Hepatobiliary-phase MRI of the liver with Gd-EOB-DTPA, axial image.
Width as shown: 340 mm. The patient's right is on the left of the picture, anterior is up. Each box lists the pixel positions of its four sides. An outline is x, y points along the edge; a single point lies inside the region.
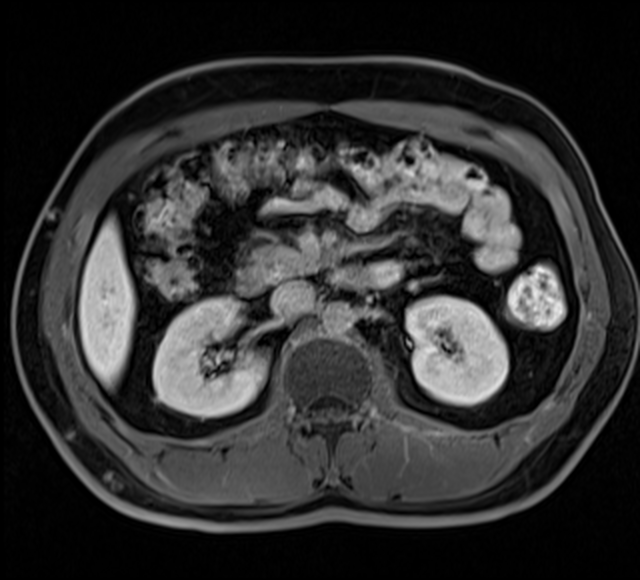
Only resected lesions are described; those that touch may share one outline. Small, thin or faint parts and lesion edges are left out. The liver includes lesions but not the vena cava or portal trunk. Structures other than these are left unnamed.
Located structures:
- Liver: outline (108, 222) (117, 232) (131, 290) (127, 347) (121, 367) (109, 383) (94, 371) (86, 355) (80, 321) (86, 264) (100, 230)
- Right paraspinal muscle group (erector spinae): outline (278, 428) (297, 434) (306, 442) (321, 440) (323, 473) (311, 480) (313, 493) (305, 497) (289, 501) (206, 499) (176, 489) (158, 469) (168, 450) (195, 450) (223, 456) (232, 448) (255, 446)
- Left paraspinal muscle group (erector spinae): outline (378, 426) (390, 434) (416, 438) (491, 440) (497, 450) (495, 471) (477, 487) (455, 495) (404, 499) (401, 493) (396, 493) (381, 501) (366, 499) (352, 489) (352, 480) (340, 461) (340, 446) (346, 434) (375, 432)
No lesion that was later resected is cut by this slice.